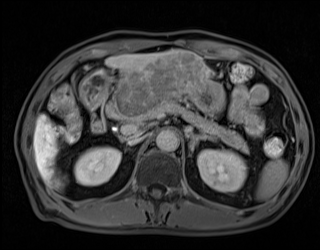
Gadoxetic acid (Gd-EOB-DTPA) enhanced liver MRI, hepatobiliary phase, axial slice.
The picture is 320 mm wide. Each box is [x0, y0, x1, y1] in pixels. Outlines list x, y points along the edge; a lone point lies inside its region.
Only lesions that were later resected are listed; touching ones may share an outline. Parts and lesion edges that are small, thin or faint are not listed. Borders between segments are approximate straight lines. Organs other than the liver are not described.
{"S3": "(149, 81)", "S5": "(44, 139)", "S6": "(45, 159)", "lesion": "[111, 52, 210, 118]; in S3; longest diameter 105 mm here; hypointense to the surrounding liver"}